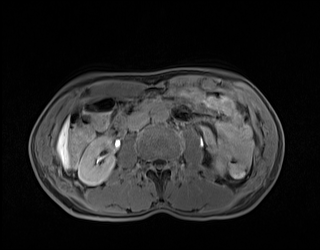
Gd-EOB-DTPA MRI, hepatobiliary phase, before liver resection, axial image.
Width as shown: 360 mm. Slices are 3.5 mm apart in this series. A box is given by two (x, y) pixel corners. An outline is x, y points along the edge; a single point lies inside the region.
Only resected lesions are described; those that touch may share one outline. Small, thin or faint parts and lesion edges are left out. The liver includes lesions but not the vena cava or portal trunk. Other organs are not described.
Liver: outline (69, 115) (70, 115) (70, 119) (69, 120) (69, 129) (68, 130) (68, 134) (66, 140) (67, 141) (67, 151) (69, 155) (69, 168) (66, 169) (64, 168) (62, 162) (60, 159) (60, 157) (56, 150) (56, 146) (57, 145) (57, 138) (61, 132) (63, 124) (66, 118). The right paraspinal muscle group (erector spinae) is seen at outline (137, 178) (139, 178) (142, 182) (147, 181) (152, 183) (154, 186) (156, 199) (147, 208) (139, 210) (132, 210) (129, 208) (122, 209) (115, 204) (111, 204) (104, 208) (98, 208) (90, 204) (85, 197) (88, 191) (102, 190). Left paraspinal muscle group (erector spinae): outline (185, 176) (192, 178) (201, 177) (204, 180) (226, 187) (231, 192) (231, 201) (222, 208) (211, 209) (204, 209) (201, 207) (181, 208) (174, 206) (167, 200) (167, 184) (172, 179) (177, 180) (180, 177).
No lesion that was later resected is cut by this slice.